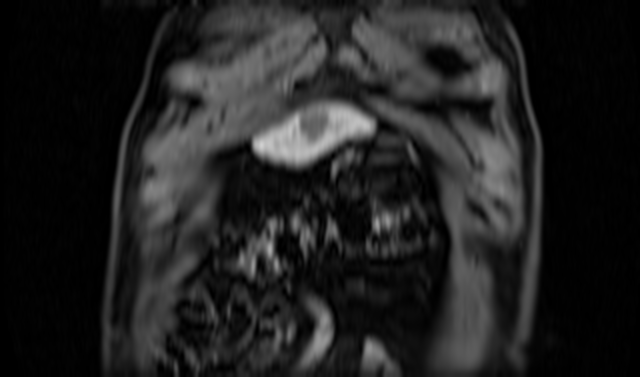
Hepatobiliary-phase MRI of the liver with Gd-EOB-DTPA, coronal reconstruction from the axial series.
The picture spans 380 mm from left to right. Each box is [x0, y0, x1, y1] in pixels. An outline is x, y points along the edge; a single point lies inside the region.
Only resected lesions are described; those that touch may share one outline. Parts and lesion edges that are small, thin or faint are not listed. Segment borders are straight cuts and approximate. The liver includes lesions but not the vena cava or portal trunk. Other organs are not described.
{"liver": "outline 293,106 356,106 359,112 368,112 377,122 368,140 345,140 328,158 319,158 308,170 273,170 270,164 256,157 250,136 265,135 273,124 290,116", "lesion": "outline 319,106 323,112 329,113 327,119 329,128 323,131 320,140 305,140 304,136 300,134 296,122 298,113 316,112; in segments II and III; longest diameter 22 mm here; hypointense relative to the liver"}